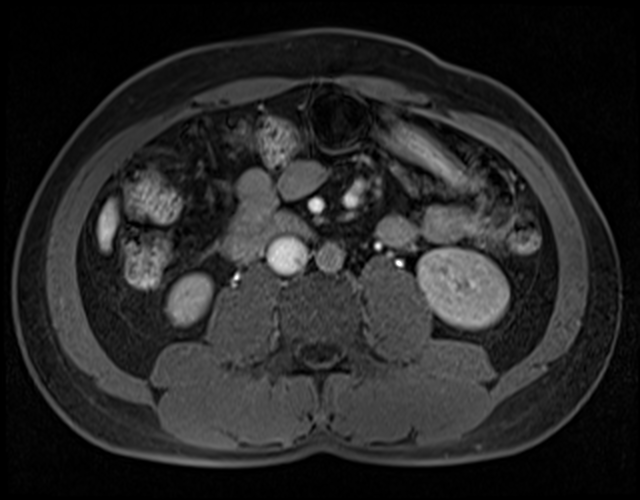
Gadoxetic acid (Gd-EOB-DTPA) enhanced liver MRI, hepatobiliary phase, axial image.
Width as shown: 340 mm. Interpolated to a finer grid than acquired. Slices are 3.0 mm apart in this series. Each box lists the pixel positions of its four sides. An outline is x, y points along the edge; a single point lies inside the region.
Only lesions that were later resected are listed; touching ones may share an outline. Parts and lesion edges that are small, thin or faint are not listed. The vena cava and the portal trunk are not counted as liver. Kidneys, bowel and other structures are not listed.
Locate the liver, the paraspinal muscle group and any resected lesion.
The liver occupies outline (106, 206) (111, 206) (115, 212) (115, 225) (113, 226) (113, 231) (111, 232) (107, 243) (102, 243) (102, 236) (100, 235) (100, 216). The right paraspinal muscle group occupies outline (238, 378) (265, 382) (270, 388) (279, 388) (282, 380) (305, 382) (313, 400) (313, 409) (307, 414) (307, 431) (285, 441) (210, 443) (182, 437) (164, 423) (162, 400) (168, 394) (216, 380). The left paraspinal muscle group lies at outline (426, 368) (437, 368) (444, 374) (461, 376) (477, 384) (489, 398) (489, 407) (481, 421) (459, 435) (429, 443) (420, 443) (413, 429) (397, 439) (358, 441) (332, 427) (334, 418) (328, 413) (328, 394) (334, 380) (391, 380).
No resected lesion lies on this slice.